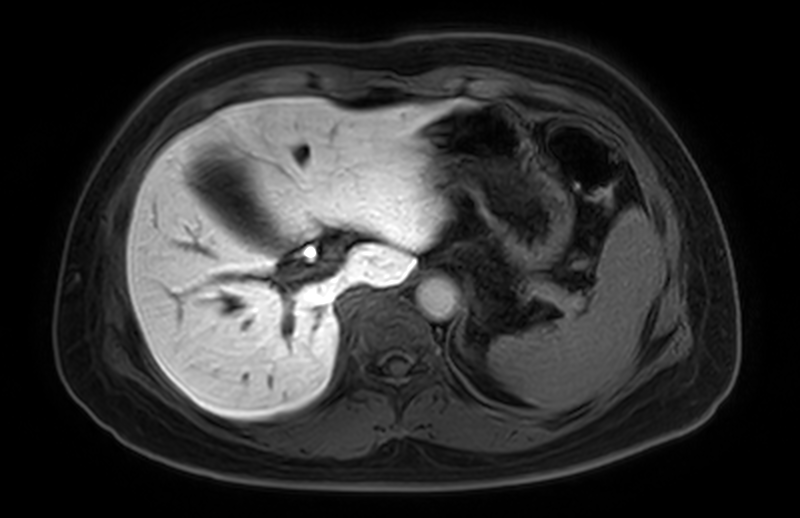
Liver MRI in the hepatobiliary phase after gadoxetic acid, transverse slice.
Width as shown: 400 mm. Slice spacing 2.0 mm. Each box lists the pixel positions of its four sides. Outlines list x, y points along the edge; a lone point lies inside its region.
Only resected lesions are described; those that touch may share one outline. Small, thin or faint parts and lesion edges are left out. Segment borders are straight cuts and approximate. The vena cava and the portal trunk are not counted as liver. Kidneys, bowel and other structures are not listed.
{"liver": "left=126, top=98, right=479, bottom=417", "spleen": "outline (628, 210) (639, 210) (645, 218) (653, 250) (651, 293) (633, 347) (601, 387) (577, 401) (540, 405) (524, 397) (492, 369) (492, 346) (506, 334) (525, 336) (581, 316) (598, 287) (612, 224)", "hepatic lesion": "left=424, top=160, right=447, bottom=189; in Couinaud segment III; measuring 15 mm on this slice; hypointense relative to the liver"}